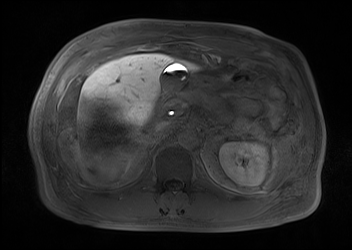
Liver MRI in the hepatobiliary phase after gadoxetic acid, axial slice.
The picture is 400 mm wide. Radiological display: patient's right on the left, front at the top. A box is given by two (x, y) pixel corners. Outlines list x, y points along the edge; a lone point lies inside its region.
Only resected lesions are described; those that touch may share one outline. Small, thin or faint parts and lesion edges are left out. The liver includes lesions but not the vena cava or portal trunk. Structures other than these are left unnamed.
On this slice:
- Liver: outline (132, 54) (176, 56) (200, 65) (205, 70) (192, 70) (177, 61) (169, 63) (162, 70) (159, 78) (158, 98) (148, 120) (141, 127) (137, 150) (130, 160) (126, 171) (117, 179) (111, 180) (91, 174) (81, 163) (76, 126) (77, 102) (84, 82) (96, 69) (119, 57)
- Right back muscle group (paraspinal): (134, 207)
- Left back muscle group (paraspinal): outline (207, 193) (228, 203) (256, 200) (269, 195) (270, 197) (254, 214) (216, 222) (190, 220) (184, 216) (183, 210) (179, 211) (176, 208) (177, 199) (181, 195) (184, 195) (188, 204) (191, 205) (196, 200) (196, 194) (205, 195)
- Lesion: outline (84, 95) (108, 98) (114, 103) (117, 103) (123, 107) (125, 119) (134, 126) (139, 133) (138, 147) (131, 159) (127, 160) (117, 155) (85, 155) (80, 152) (78, 148) (79, 131) (76, 126) (77, 102) (79, 98); longest diameter 92 mm here; darker than the surrounding parenchyma